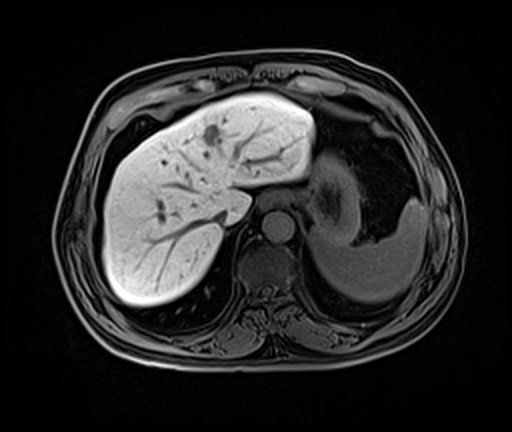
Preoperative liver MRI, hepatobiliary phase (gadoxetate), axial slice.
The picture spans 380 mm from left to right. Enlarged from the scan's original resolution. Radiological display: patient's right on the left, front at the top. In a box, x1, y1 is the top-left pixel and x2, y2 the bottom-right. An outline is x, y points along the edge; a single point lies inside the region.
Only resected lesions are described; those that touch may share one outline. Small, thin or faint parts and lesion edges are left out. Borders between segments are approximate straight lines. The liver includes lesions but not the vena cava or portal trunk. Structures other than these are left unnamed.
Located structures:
- Liver: x1=104 y1=94 x2=315 y2=305
- Spleen: outline 412,196 425,208 425,239 409,281 391,297 383,299 354,297 330,281 312,251 312,236 321,232 352,252 366,244 377,244 396,231 406,202
- Hepatic lesion: x1=202 y1=124 x2=223 y2=147; lying in segment II; measuring 18 mm on this slice; hypointense to the surrounding liver